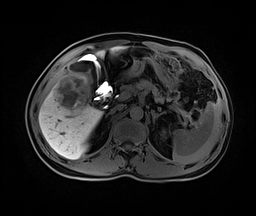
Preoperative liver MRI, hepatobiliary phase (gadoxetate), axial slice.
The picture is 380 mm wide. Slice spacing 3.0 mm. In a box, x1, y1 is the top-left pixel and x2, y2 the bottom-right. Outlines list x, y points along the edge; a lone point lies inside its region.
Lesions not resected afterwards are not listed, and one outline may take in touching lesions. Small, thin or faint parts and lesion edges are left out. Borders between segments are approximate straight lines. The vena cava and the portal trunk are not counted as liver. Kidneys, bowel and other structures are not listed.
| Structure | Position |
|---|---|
| liver | outline 65,73 87,74 90,77 92,85 91,97 87,103 93,108 105,111 102,114 98,116 100,119 99,119 88,131 85,139 85,145 87,148 86,151 77,158 71,159 67,159 66,157 59,154 50,146 42,133 41,128 39,126 39,115 41,106 52,87 and outline 103,49 104,50 104,56 103,57 101,57 100,56 96,56 96,55 95,54 97,52 98,52 99,51 101,51 and outline 114,46 128,46 129,47 125,49 122,49 121,52 116,55 112,55 110,53 109,54 109,49 |
| spleen | outline 210,106 211,106 213,110 213,124 211,132 202,146 188,154 177,153 176,144 174,140 176,134 181,130 189,130 196,127 199,124 200,117 |
| hepatic lesion | outline 67,76 74,76 76,78 82,79 87,88 87,95 84,101 79,107 74,109 65,108 54,99 53,95 53,89 55,87 55,85 57,84 62,78; lying in Couinaud segment V; 53 mm across on this slice; darker than the surrounding parenchyma |